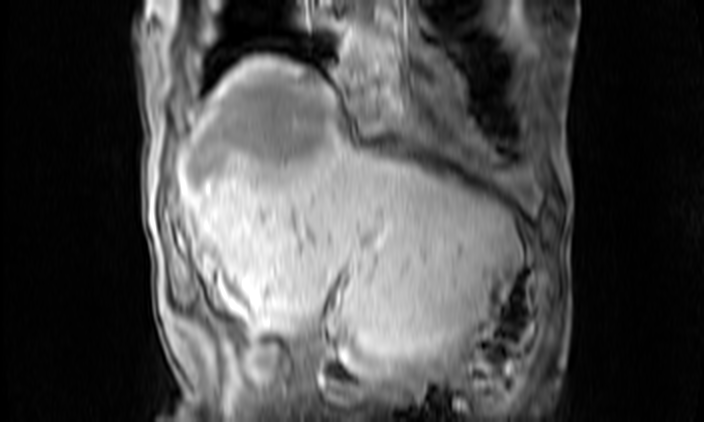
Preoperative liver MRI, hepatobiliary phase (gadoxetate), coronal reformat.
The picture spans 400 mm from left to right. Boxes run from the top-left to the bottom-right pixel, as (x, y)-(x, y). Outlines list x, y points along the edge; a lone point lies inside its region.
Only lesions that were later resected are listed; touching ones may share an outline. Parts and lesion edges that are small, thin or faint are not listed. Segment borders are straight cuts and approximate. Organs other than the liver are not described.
{"segment II": "outline (385, 158) (389, 164) (417, 164) (421, 174) (446, 179) (449, 185) (462, 185) (465, 190) (482, 195) (484, 200) (496, 200) (499, 206) (506, 206) (507, 220) (515, 228) (521, 252) (364, 252) (384, 230) (384, 196) (390, 193)", "segment III": "outline (361, 253) (521, 253) (521, 257) (519, 267) (511, 268) (491, 291) (487, 315) (477, 317) (475, 330) (463, 338) (450, 358) (431, 363) (426, 374) (365, 374) (352, 357) (356, 344) (336, 320) (342, 309) (346, 269)", "segment IV": "outline (276, 58) (329, 85) (345, 127) (341, 141) (382, 158) (389, 175) (383, 230) (354, 263) (339, 270) (317, 320) (302, 331) (251, 326) (244, 299) (254, 294) (258, 267) (258, 212) (268, 183) (268, 143) (282, 77)", "segment V": "outline (228, 274) (252, 274) (253, 294) (245, 294) (242, 299) (240, 294) (236, 294) (238, 286) (234, 283) (233, 279) (228, 278)", "segment VIII": "outline (255, 53) (275, 54) (281, 75) (277, 114) (257, 212) (257, 267) (254, 274) (228, 273) (214, 252) (194, 241) (196, 233) (182, 214) (176, 164) (206, 96) (239, 58)", "liver lesion": "outline (246, 69) (289, 69) (309, 80) (301, 95) (329, 96) (333, 125) (345, 127) (331, 162) (312, 173) (257, 173) (231, 157) (204, 194) (180, 199) (190, 149) (210, 135) (204, 112) (228, 104) (222, 91); lying in segments IV and VIII; measuring 103 mm on this slice; hypointense to the surrounding liver"}